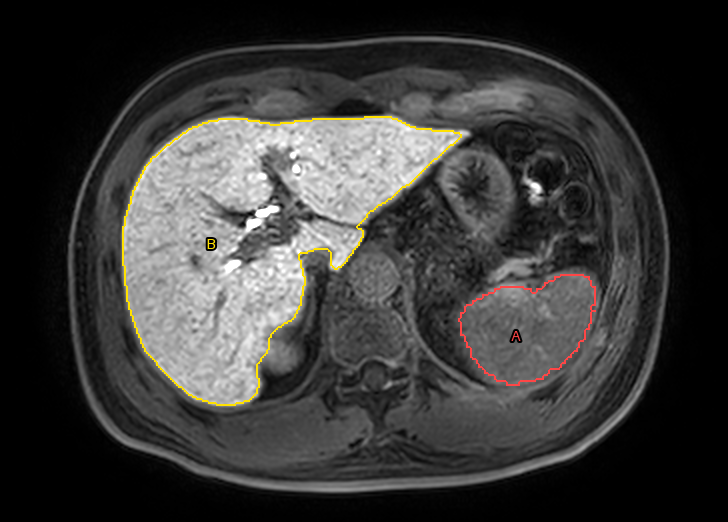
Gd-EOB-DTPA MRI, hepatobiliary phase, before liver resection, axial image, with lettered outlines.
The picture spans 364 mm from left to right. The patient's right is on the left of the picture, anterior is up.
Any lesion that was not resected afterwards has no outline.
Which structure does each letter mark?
A: spleen
B: liver